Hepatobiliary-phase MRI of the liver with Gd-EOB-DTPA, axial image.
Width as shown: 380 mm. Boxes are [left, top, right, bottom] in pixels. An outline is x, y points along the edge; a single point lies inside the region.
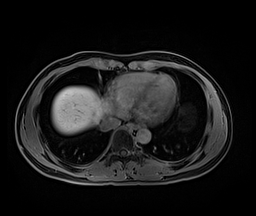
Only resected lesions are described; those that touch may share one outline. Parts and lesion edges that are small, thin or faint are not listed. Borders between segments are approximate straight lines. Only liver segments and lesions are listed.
Segment IV (left medial section): outline 69,87 84,87 93,91 104,105 103,113 100,116 97,114 79,98 68,90 67,88. Segment VII (right posterior section, superior) is seen at [56, 126, 88, 133]. Segment VIII (right anterior section, superior): outline 64,89 69,91 98,115 98,121 91,125 55,125 52,118 53,103 56,96.
No lesion that was later resected is cut by this slice.